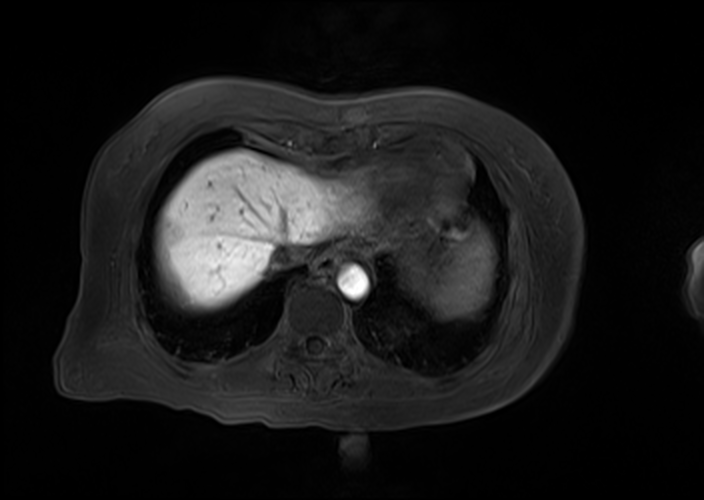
Gadoxetic acid (Gd-EOB-DTPA) enhanced liver MRI, hepatobiliary phase, transverse slice.
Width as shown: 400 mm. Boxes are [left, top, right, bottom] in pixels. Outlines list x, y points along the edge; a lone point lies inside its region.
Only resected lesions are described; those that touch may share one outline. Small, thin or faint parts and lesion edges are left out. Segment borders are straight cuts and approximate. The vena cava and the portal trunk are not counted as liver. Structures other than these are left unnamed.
{"liver": "outline 226,152 257,154 288,170 297,170 315,182 329,204 329,227 315,241 290,241 280,237 273,244 269,261 257,281 229,303 213,307 194,305 185,299 174,303 164,293 162,268 158,265 156,251 162,210 178,186 204,160", "focal liver lesion": "outline 162,268 163,273 168,280 181,284 181,291 183,292 183,301 181,303 174,303 164,293 164,286 162,285; in segment 8; measuring 21 mm on this slice; hypointense to the surrounding liver"}